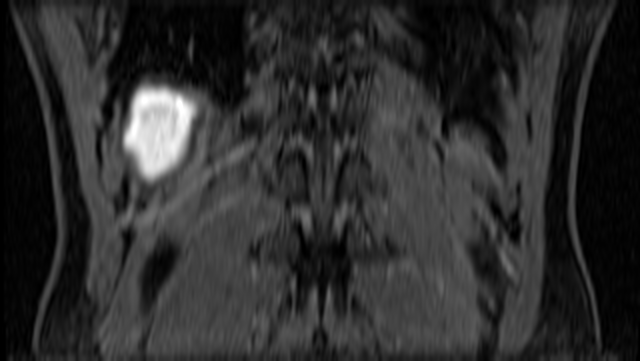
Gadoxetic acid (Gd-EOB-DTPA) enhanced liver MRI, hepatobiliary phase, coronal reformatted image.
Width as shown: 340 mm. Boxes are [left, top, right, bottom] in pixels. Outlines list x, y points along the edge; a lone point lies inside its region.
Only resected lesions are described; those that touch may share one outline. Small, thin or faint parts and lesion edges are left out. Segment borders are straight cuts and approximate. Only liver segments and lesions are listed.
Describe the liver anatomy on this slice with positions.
Segment VI: outline 129,129 187,130 187,133 174,163 161,168 158,174 145,174 136,153 126,145. Segment VII occupies outline 139,90 170,90 173,96 180,96 191,108 187,129 131,129 132,108.